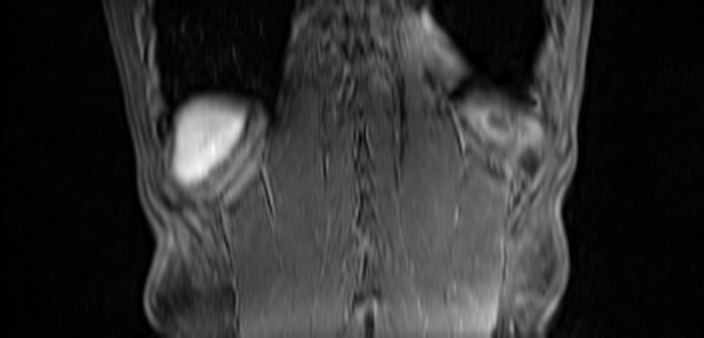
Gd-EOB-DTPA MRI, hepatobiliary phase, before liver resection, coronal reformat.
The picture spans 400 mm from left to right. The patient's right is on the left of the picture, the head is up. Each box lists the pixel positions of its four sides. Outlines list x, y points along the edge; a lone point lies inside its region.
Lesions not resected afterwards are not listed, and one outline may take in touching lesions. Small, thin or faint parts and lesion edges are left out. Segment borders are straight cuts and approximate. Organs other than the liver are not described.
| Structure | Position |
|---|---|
| Couinaud segment VI | outline (176, 132) (241, 132) (241, 135) (227, 157) (213, 163) (198, 184) (181, 184) (174, 172) |
| Couinaud segment VII | outline (191, 95) (226, 95) (229, 100) (242, 100) (247, 107) (243, 117) (245, 125) (241, 131) (176, 131) (178, 122) (174, 117) (180, 114) (180, 101) (188, 100) |
No lesion that was later resected is cut by this slice.